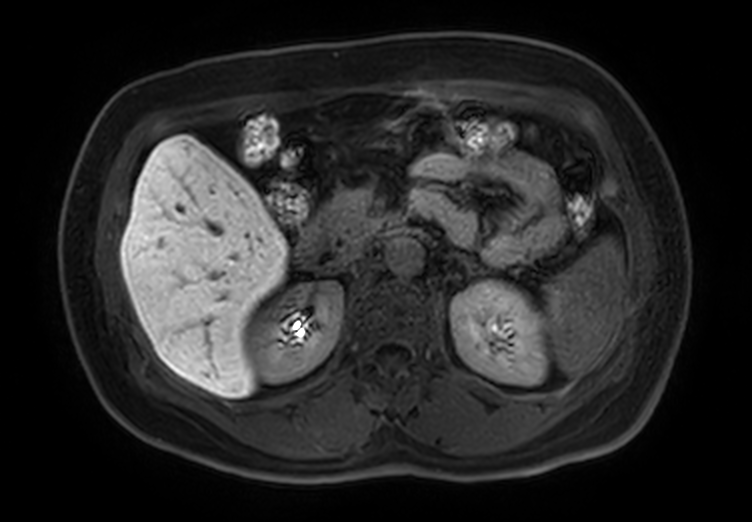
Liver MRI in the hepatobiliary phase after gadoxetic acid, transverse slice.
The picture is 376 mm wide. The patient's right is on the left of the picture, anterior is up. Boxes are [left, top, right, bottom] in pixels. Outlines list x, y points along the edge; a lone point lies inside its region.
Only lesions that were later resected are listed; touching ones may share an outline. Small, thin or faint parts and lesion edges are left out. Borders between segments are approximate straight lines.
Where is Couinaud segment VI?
Outline 124,274 281,276 251,306 243,320 241,349 251,372 249,393 226,397 174,371 154,349.
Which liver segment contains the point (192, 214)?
Couinaud segment V.
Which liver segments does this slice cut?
Couinaud segments V and VI.
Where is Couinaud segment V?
Outline 176,136 193,138 251,186 283,238 281,275 124,273 122,240 130,221 136,184 150,154 162,142.
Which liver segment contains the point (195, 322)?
Couinaud segment VI.